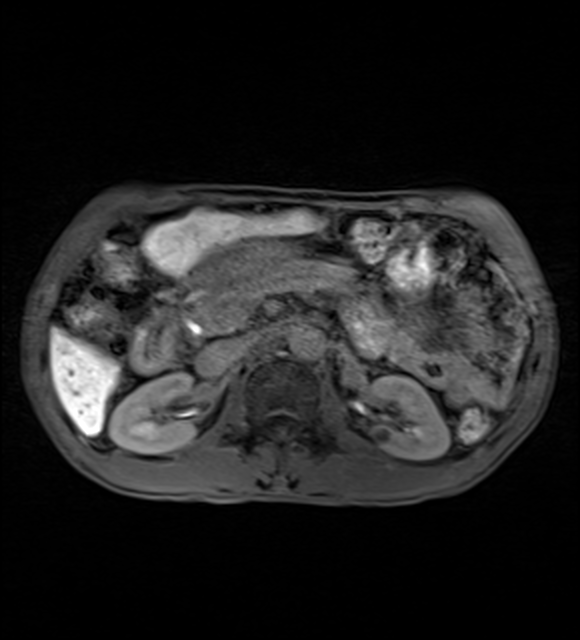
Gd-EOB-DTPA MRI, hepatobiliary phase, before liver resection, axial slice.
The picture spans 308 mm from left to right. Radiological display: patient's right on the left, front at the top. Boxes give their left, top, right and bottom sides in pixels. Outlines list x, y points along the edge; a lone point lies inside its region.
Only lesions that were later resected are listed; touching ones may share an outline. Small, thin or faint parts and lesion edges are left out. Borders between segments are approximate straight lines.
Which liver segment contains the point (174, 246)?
Segment III.
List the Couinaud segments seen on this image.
Segments III, V and VI.
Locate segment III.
Outline (194, 212) (233, 214) (244, 218) (277, 218) (292, 212) (303, 212) (315, 220) (315, 227) (303, 233) (254, 233) (214, 243) (206, 247) (187, 269) (177, 273) (166, 271) (150, 261) (144, 249) (146, 234) (162, 224) (181, 220).
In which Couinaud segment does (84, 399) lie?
Segment VI.
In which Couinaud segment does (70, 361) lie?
Segment V.